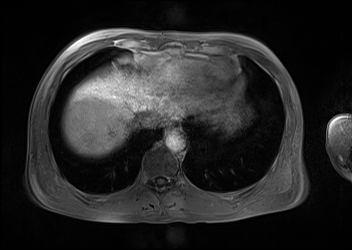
Gadoxetic acid (Gd-EOB-DTPA) enhanced liver MRI, hepatobiliary phase: 8 axial slices through the liver, ordered from head to feet.
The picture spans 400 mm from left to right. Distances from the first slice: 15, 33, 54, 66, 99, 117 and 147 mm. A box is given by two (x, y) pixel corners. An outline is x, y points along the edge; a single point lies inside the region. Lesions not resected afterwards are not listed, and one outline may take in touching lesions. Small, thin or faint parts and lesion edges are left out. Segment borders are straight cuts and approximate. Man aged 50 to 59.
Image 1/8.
Shows Couinaud segments IV, VII and VIII. Hepatic lesion at (61, 97)-(122, 152), lying in Couinaud segment VII, longest diameter 70 mm here, hypointense relative to the liver.
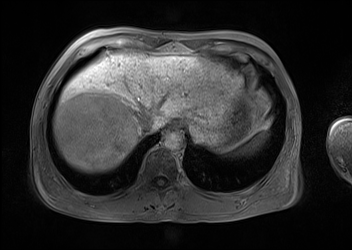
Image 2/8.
Shows Couinaud segments I, II, IV, VII and VIII. Hepatic lesion at (51, 93)-(135, 170), located in Couinaud segment VII, longest diameter 95 mm here, hypointense to the surrounding liver.
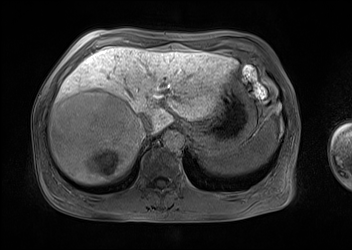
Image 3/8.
Shows Couinaud segments I, II, IV, VII and VIII. Hepatic lesion at (49, 90)-(139, 183), in Couinaud segment VII, longest diameter 112 mm here, hypointense relative to the liver.
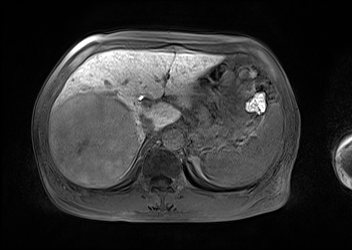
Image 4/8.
Shows Couinaud segments I, III, IV, VII and VIII. Hepatic lesion at (50, 93)-(136, 184), lying in Couinaud segment VII, longest diameter 109 mm here, hypointense to the surrounding liver.
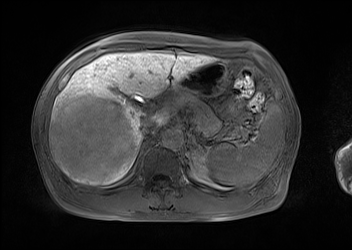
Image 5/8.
Shows Couinaud segments I, III, IV, VII and VIII. Hepatic lesion at (50, 96)-(135, 180), in Couinaud segment VII, longest diameter 103 mm here, hypointense relative to the liver.
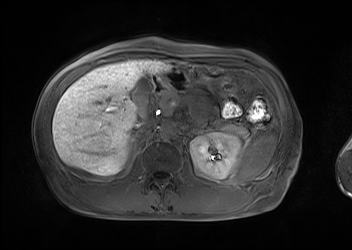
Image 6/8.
Shows Couinaud segments IV, V and VI.
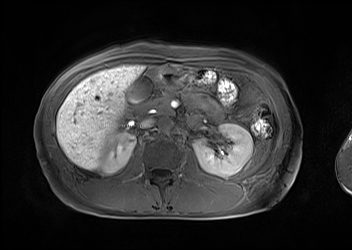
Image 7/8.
Shows Couinaud segments V and VI.
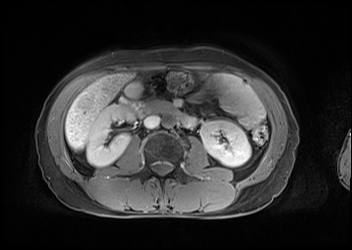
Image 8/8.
Shows Couinaud segments V and VI.
Summary: hepatic lesion in Couinaud segment VII with extension into Couinaud segment VI, up to 112 mm across; later resected. Histology of the resected specimen: hepatocellular carcinoma.